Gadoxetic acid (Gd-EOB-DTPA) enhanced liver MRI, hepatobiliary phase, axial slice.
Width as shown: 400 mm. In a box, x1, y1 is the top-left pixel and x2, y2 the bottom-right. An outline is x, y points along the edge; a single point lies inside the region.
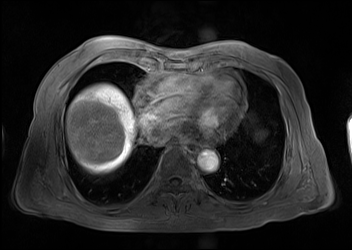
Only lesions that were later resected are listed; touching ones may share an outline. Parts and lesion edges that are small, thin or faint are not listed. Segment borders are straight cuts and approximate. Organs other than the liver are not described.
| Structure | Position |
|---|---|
| segment IV (left medial section) | outline 101,85 111,86 118,90 127,102 130,114 85,89 |
| segment VII (right posterior section, superior) | outline 126,145 128,146 128,150 125,156 120,162 107,170 93,170 84,165 77,158 |
| segment VIII (right anterior section, superior) | outline 84,89 131,116 132,134 128,144 79,157 72,153 67,141 66,116 70,104 |
| liver lesion | outline 81,99 92,99 111,105 119,114 124,133 124,142 122,153 115,160 103,164 87,164 77,157 75,149 71,145 68,138 67,123 71,114 72,106; located in segment VIII, partly also segment VII; measuring 81 mm on this slice; darker than the surrounding parenchyma |